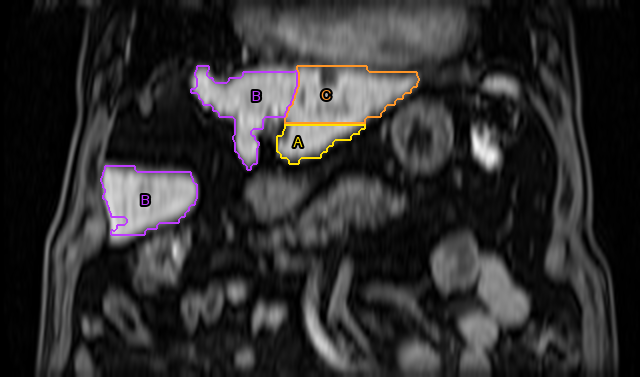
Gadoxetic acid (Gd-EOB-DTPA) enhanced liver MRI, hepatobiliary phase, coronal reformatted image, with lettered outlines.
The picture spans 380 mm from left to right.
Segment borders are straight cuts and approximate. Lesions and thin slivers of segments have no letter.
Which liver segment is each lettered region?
A: segment III
B: segment IV
C: segment II